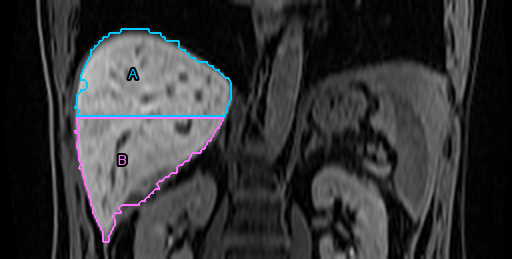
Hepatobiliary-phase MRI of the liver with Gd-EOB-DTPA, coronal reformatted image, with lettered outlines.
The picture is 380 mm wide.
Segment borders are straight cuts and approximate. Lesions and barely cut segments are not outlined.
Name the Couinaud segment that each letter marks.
A: Couinaud segment VII
B: Couinaud segment VI